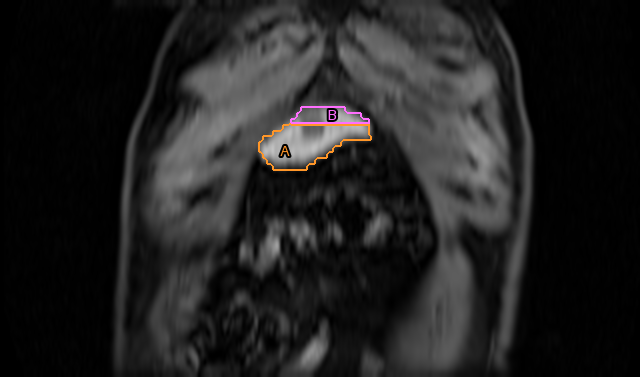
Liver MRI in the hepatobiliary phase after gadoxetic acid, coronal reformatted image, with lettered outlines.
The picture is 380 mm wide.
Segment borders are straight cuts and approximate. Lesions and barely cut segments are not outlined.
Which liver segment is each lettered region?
A: segment 3
B: segment 2